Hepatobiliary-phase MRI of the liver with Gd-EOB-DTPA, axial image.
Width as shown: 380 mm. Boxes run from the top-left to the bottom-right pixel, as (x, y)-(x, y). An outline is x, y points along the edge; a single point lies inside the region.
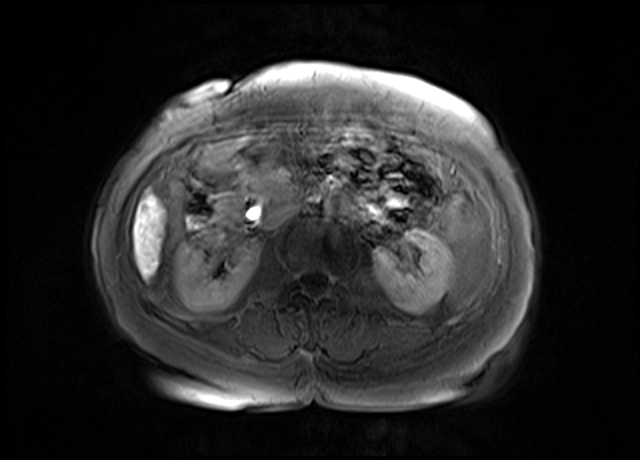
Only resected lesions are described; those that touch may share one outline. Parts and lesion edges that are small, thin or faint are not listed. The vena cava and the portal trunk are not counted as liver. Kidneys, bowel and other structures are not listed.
{"liver": "(136, 194)-(159, 275)", "spleen": "(450, 202)-(491, 309)", "right paraspinal musculature": "(200, 304)-(299, 359)", "left paraspinal musculature": "(322, 316)-(429, 365)"}